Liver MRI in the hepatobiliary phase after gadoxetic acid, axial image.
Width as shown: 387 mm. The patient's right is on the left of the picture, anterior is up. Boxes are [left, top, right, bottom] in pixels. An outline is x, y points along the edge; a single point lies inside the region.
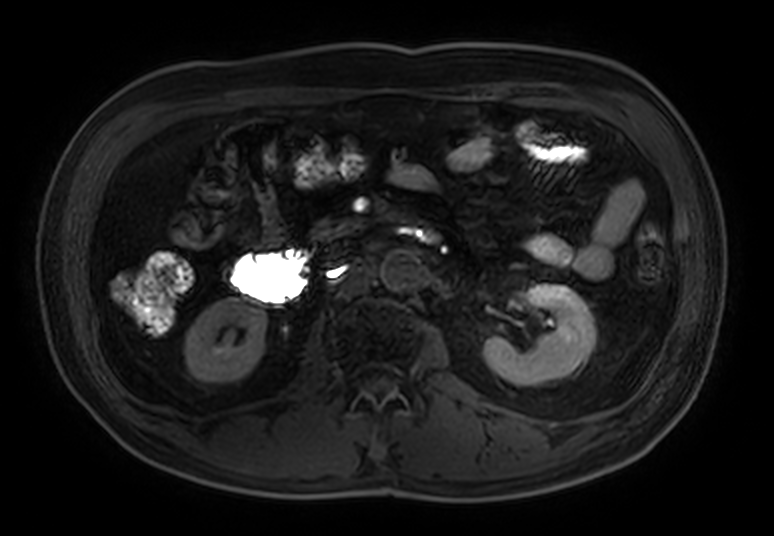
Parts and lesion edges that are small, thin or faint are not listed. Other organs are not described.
The right paraspinal muscle group (erector spinae) lies at [208, 402, 371, 473]. The left paraspinal muscle group (erector spinae) lies at [388, 390, 549, 479].